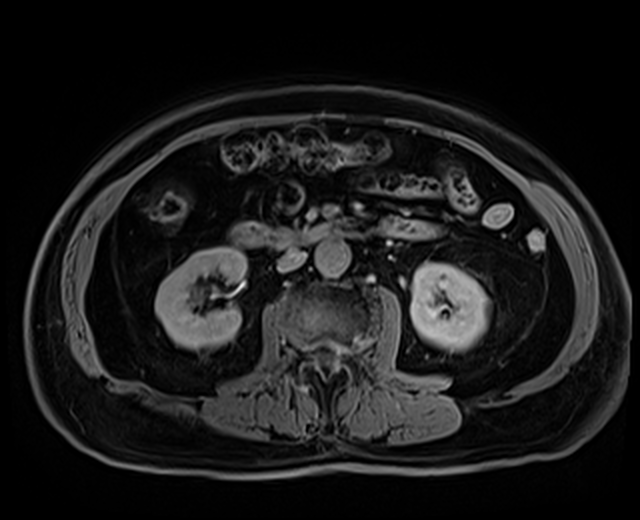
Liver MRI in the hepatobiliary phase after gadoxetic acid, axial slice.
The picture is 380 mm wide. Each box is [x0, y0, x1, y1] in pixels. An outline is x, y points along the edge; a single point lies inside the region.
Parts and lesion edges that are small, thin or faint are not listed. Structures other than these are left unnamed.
Located structures:
- Right paraspinal muscle group (erector spinae): [200, 378, 317, 441]
- Left paraspinal muscle group (erector spinae): [336, 384, 459, 445]